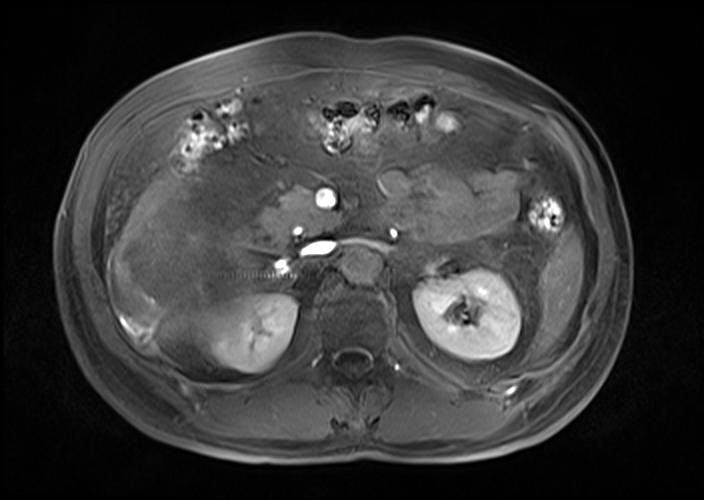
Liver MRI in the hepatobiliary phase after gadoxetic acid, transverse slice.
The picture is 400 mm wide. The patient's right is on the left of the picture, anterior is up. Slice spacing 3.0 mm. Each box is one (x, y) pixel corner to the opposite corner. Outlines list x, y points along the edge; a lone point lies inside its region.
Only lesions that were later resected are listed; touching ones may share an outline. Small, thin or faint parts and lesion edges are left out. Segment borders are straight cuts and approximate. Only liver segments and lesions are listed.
{"S5": "(106, 160) to (275, 341)", "focal liver lesion": "(106, 182) to (239, 341); in S5; measuring 94 mm on this slice"}